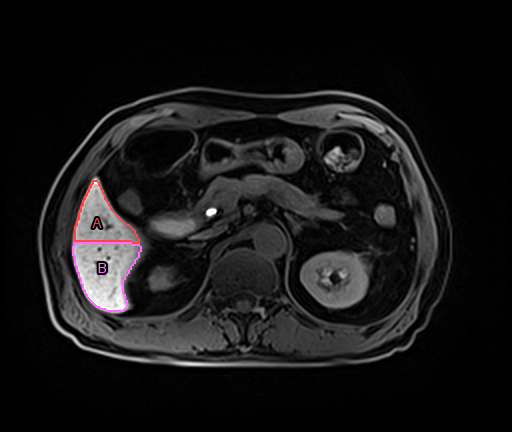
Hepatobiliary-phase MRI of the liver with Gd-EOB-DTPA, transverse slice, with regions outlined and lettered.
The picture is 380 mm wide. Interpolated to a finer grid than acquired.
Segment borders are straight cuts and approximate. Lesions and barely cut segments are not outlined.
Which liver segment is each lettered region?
A: S5
B: S6